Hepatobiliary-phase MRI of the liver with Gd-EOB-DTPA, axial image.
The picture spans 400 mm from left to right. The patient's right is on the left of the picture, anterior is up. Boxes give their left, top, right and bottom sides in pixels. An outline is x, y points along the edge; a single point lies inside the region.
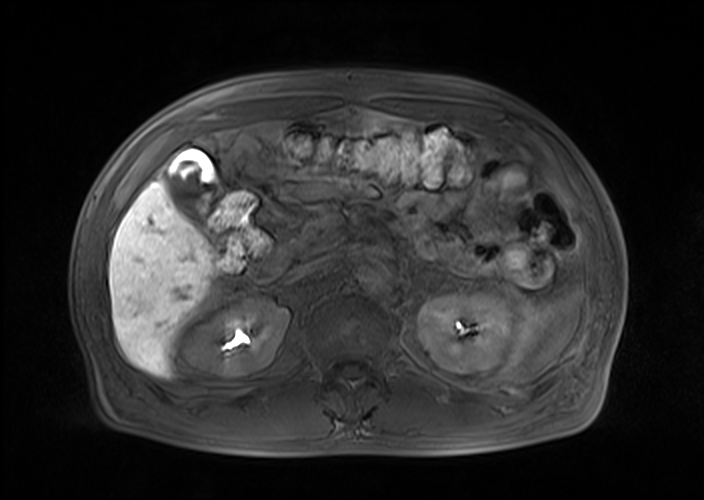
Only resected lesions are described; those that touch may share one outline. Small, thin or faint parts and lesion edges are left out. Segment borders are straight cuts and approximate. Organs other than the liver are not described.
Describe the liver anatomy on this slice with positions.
Segment 5: (158, 260). Segment 6: (146, 338).